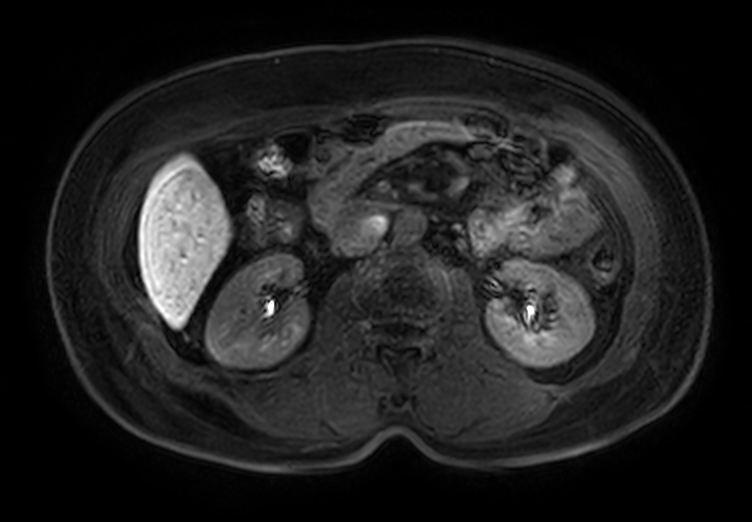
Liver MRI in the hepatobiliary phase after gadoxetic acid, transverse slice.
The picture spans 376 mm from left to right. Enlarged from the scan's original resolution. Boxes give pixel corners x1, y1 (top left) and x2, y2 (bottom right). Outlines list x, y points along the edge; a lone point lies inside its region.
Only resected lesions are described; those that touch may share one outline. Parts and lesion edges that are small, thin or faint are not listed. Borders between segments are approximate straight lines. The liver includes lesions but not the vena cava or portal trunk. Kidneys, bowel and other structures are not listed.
The liver is seen at x1=140 y1=158 x2=227 y2=327. The right paraspinal muscle group lies at x1=248 y1=362 x2=393 y2=437. Left paraspinal muscle group: x1=406 y1=352 x2=549 y2=435.